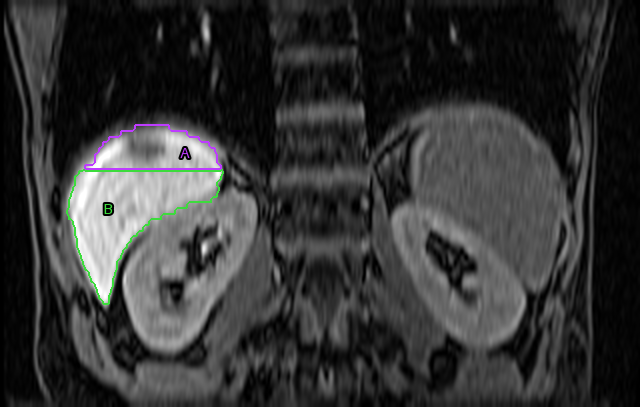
Hepatobiliary-phase MRI of the liver with Gd-EOB-DTPA, coronal reformat, with lettered outlines.
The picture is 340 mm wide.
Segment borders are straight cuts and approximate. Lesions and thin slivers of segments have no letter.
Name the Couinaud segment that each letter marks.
A: segment VII
B: segment VI